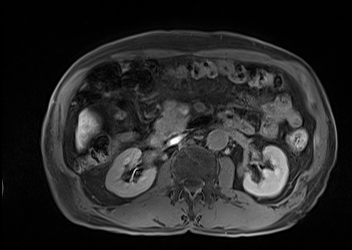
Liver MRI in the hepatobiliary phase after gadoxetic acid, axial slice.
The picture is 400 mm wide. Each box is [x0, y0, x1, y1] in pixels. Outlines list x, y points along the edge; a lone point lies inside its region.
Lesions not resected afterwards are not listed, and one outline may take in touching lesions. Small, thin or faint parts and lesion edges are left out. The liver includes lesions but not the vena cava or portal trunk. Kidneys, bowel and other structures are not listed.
The liver is seen at [77, 111, 96, 146]. The right paraspinal muscle group (erector spinae) occupies [111, 195, 186, 226]. Left paraspinal muscle group (erector spinae): [193, 199, 274, 227].
No lesion that was later resected is cut by this slice.